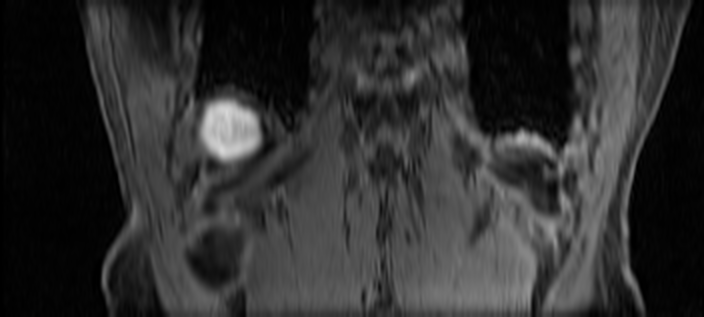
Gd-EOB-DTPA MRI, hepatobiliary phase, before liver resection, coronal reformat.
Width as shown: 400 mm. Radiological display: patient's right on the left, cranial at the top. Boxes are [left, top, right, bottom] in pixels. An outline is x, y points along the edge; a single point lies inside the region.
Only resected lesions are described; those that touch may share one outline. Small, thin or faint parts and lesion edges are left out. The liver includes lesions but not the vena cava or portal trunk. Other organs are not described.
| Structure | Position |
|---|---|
| liver | outline 221,100 230,100 233,106 250,111 255,122 255,146 250,152 241,152 239,157 218,157 202,135 206,112 211,106 218,106 |
This slice passes through no resected lesion.